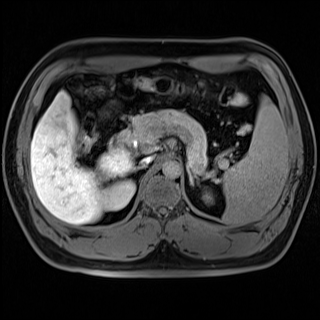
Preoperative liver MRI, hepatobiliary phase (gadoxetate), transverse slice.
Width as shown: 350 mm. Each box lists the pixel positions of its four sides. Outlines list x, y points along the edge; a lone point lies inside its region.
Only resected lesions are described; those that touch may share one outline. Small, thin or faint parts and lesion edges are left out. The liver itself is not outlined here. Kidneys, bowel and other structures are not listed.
The spleen is seen at left=223, top=96, right=287, bottom=222. The right paraspinal muscle group (erector spinae) is seen at left=69, top=220, right=159, bottom=259. Left paraspinal muscle group (erector spinae): left=167, top=216, right=261, bottom=259.